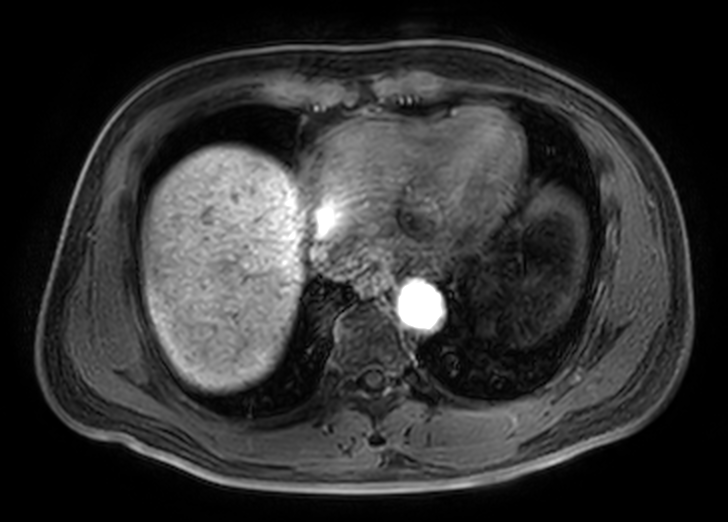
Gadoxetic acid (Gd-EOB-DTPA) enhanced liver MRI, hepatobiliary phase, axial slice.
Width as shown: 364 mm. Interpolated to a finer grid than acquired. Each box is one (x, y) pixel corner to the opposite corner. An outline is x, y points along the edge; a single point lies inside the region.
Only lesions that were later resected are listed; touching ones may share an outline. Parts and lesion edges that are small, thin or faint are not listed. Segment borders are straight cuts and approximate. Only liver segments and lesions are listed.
Located structures:
- Segment IV: outline 210,148 243,148 277,164 295,190 299,227 178,167
- Segment VII: (146, 254) to (301, 389)
- Segment VIII: outline 176,168 297,226 297,253 146,271 144,234 152,200 160,184
No lesion that was later resected is cut by this slice.